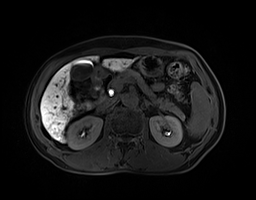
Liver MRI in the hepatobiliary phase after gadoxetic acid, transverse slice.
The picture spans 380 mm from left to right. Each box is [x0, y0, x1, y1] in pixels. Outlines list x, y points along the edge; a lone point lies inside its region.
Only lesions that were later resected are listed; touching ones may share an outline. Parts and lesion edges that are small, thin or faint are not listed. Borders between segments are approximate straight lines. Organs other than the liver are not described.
Anatomy and findings:
- Segment III: (115, 64)
- Segment V: (56, 93)
- Segment VI: (54, 117)
No resected lesion lies on this slice.